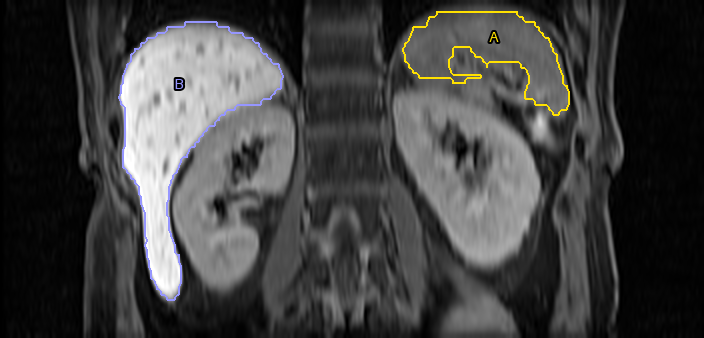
Gadoxetic acid (Gd-EOB-DTPA) enhanced liver MRI, hepatobiliary phase, coronal reformat, with regions outlined and lettered.
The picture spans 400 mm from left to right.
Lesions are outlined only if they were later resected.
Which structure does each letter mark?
A: spleen
B: liver